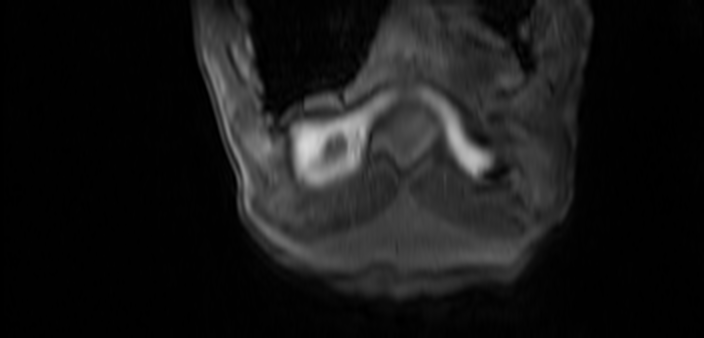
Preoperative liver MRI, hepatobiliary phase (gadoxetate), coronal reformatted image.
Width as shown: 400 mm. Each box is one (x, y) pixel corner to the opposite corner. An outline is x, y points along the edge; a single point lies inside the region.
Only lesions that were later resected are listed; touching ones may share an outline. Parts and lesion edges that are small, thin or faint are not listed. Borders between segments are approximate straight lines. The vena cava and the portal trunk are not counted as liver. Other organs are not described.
The liver occupies box (294, 111) to (371, 184) and outline 441,106 446,106 451,112 455,125 459,128 465,141 469,143 469,146 478,148 483,154 489,167 485,168 482,173 467,173 460,159 456,157 454,149 448,141 446,130 448,122 442,114. The hepatic lesion occupies outline 329,132 343,133 345,141 349,143 347,157 343,157 340,163 331,163 328,168 309,168 309,164 322,162 322,143 326,141, lying in Couinaud segment IV, measuring 28 mm on this slice, hypointense to the surrounding liver.